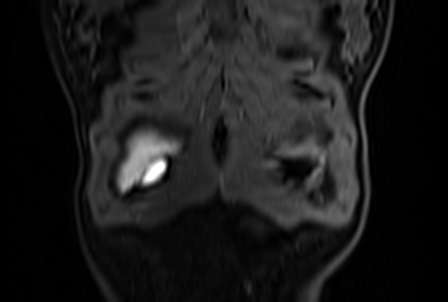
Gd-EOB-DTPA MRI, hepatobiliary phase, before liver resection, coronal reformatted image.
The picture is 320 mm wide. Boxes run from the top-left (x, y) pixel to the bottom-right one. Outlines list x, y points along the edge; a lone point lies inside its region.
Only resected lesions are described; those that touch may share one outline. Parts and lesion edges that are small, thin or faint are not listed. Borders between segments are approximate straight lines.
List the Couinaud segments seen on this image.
Couinaud segment V.